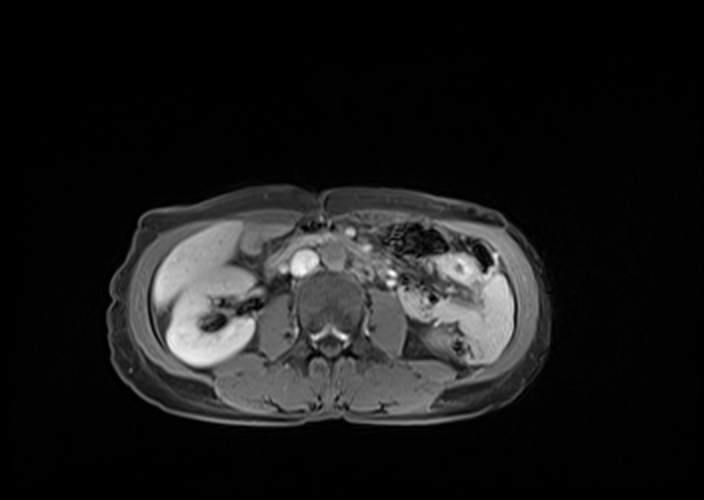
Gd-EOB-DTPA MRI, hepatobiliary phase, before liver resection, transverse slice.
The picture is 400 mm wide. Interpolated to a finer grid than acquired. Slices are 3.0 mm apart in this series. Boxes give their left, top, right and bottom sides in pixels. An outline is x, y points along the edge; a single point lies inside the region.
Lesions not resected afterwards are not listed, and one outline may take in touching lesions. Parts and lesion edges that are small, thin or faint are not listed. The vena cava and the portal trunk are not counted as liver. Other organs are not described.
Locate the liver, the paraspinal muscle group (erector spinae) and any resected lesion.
Liver: outline (222, 222) (239, 224) (239, 233) (227, 259) (184, 285) (171, 301) (158, 305) (154, 301) (154, 280) (168, 256) (182, 242). The right paraspinal muscle group (erector spinae) occupies left=216, top=364, right=321, bottom=413. Left paraspinal muscle group (erector spinae): left=336, top=364, right=439, bottom=413.
No lesion that was later resected is cut by this slice.